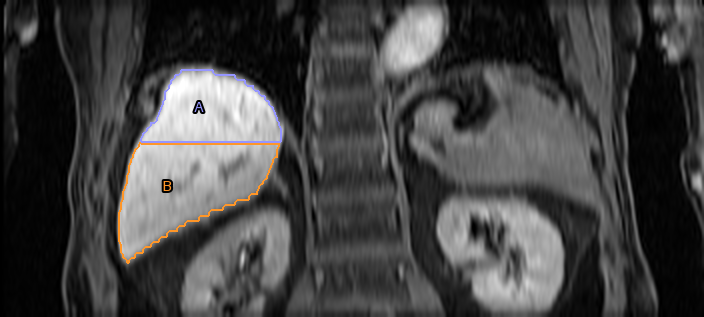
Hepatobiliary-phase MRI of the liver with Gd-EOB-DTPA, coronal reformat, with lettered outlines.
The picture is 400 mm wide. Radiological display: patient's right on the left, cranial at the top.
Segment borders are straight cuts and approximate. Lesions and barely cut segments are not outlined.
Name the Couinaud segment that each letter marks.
A: S7
B: S6